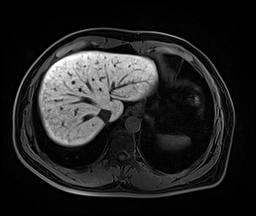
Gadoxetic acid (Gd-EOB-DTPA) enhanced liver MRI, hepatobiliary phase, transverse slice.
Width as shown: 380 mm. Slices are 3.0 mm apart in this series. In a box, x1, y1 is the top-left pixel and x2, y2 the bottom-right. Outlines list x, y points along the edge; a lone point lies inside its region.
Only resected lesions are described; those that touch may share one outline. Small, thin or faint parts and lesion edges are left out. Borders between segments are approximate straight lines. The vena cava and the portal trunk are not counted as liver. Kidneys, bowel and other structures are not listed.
The liver is seen at x1=39 y1=51 x2=157 y2=145. Spleen: x1=159 y1=134 x2=189 y2=148.